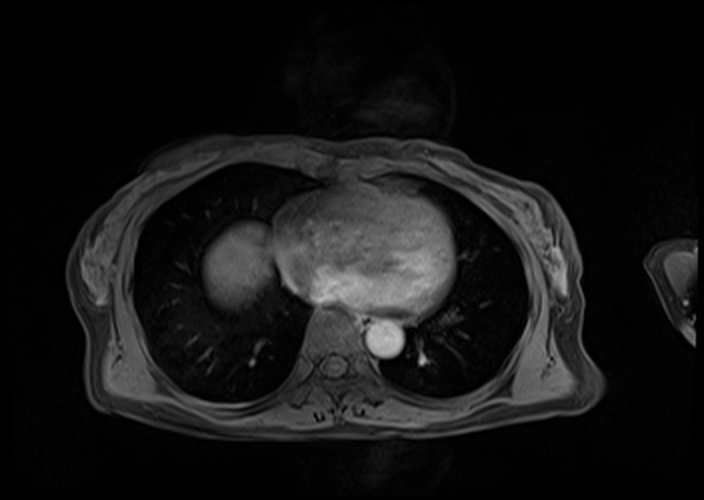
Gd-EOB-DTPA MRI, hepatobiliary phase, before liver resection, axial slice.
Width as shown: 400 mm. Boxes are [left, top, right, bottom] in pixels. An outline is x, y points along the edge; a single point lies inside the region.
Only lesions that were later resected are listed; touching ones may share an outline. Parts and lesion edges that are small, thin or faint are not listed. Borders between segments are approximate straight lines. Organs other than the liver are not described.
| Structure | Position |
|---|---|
| segment VII | outline 208,282 251,297 243,301 218,299 210,291 |
| segment VIII | outline 240,224 259,228 267,240 267,275 253,295 206,281 206,260 212,248 228,230 |
| focal liver lesion | outline 226,232 263,246 257,256 259,279 255,287 237,301 218,299 208,285 208,256; located in segment VIII; longest diameter 40 mm here |